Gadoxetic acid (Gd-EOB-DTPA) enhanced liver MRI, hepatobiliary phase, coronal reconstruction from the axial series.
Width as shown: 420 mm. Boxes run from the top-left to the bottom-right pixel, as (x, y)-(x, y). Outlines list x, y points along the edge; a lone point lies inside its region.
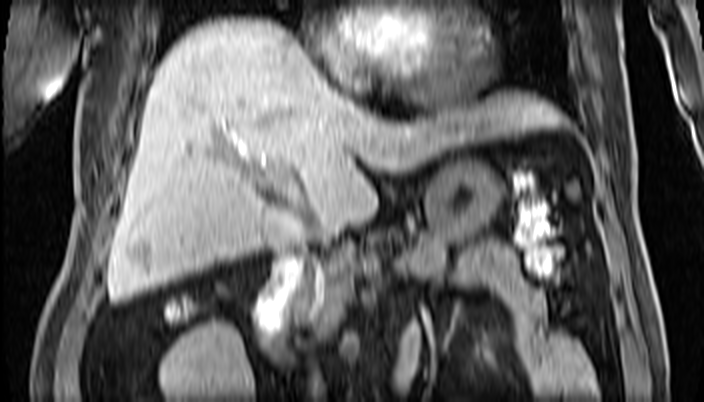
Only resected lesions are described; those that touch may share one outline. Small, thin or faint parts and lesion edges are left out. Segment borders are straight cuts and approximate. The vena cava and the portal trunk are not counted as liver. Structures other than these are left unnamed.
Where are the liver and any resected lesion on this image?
The liver lies at outline (225, 20) (274, 25) (367, 126) (438, 126) (492, 111) (501, 95) (540, 95) (563, 119) (526, 135) (443, 145) (410, 170) (357, 160) (377, 209) (340, 230) (320, 229) (296, 170) (269, 175) (257, 194) (297, 217) (298, 240) (255, 245) (110, 300) (110, 247) (160, 66) (187, 35).
This slice passes through no resected lesion.